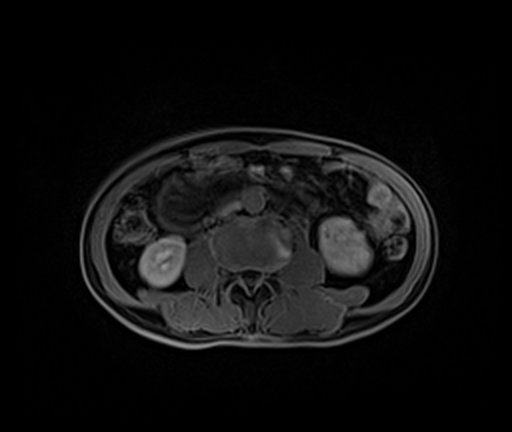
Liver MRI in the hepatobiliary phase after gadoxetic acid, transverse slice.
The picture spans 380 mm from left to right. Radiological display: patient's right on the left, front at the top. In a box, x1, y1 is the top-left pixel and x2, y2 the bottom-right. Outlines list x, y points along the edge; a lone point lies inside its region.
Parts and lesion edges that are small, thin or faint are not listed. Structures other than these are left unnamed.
The right paraspinal musculature lies at outline 178,292 227,294 229,299 241,308 241,315 245,316 247,321 241,331 233,333 212,333 205,329 176,331 166,323 162,315 162,302 167,302 170,296. Left paraspinal musculature: outline 290,284 317,290 345,306 345,315 339,329 331,335 310,333 309,329 295,333 272,333 266,327 264,310 268,304 276,301 284,286.